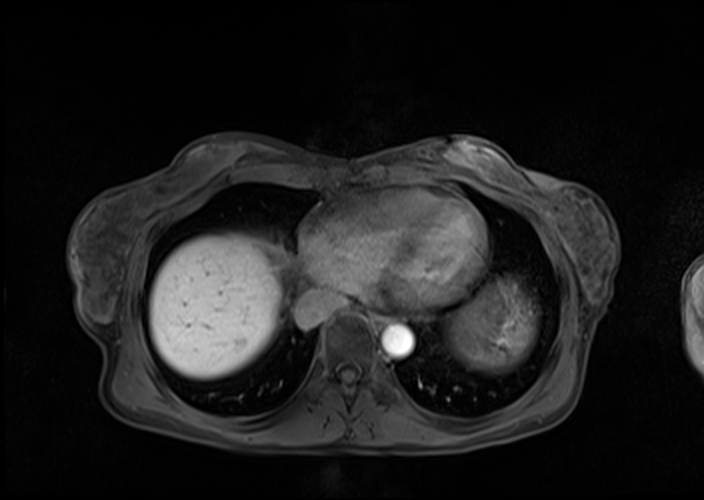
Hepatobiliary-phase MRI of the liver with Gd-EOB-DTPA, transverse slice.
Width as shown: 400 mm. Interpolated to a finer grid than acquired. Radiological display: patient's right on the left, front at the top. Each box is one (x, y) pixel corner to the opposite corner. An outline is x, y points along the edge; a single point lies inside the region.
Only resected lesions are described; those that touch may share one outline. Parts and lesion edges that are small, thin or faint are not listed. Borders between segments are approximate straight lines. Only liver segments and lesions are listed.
Located structures:
- Segment IV: (226, 262)
- Segment VII: (229, 359)
- Segment VIII: (188, 319)
No resected lesion lies on this slice.